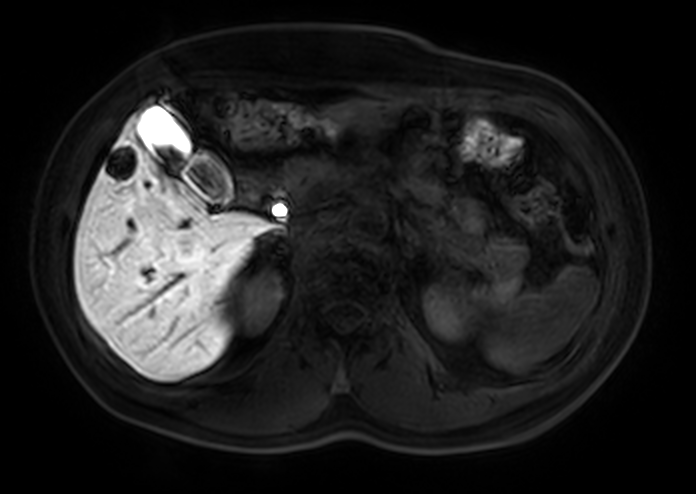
Preoperative liver MRI, hepatobiliary phase (gadoxetate), transverse slice.
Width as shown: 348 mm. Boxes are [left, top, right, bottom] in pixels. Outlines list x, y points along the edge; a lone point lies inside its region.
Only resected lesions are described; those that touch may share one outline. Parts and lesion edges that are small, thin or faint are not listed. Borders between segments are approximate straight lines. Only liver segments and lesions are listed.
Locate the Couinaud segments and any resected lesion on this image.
Segment V lies at (136, 223). Segment VI lies at (169, 325). The focal liver lesion lies at [104, 142, 143, 183], in segment V, measuring 23 mm on this slice, darker than the surrounding parenchyma.